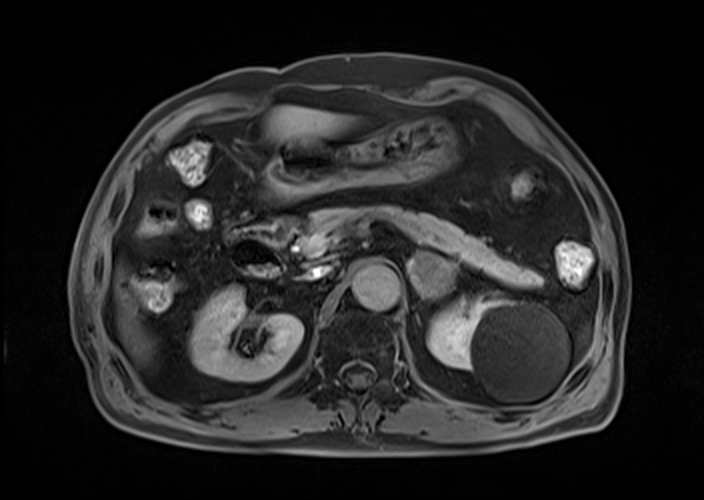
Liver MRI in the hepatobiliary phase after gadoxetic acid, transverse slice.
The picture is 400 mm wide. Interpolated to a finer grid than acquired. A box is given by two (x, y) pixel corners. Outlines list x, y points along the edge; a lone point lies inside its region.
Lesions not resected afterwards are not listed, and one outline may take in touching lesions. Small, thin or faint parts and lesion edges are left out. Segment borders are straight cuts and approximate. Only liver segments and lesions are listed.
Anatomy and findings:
- Segment III: (270, 106)-(353, 137)
- Segment VI: (132, 334)
This slice passes through no resected lesion.